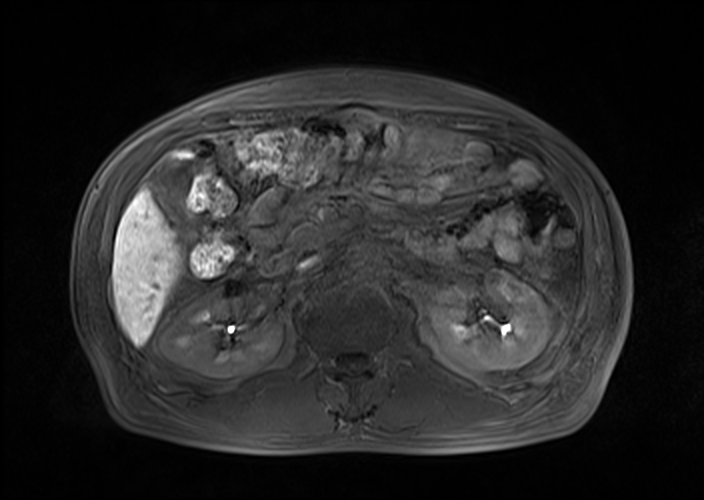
Preoperative liver MRI, hepatobiliary phase (gadoxetate), axial image.
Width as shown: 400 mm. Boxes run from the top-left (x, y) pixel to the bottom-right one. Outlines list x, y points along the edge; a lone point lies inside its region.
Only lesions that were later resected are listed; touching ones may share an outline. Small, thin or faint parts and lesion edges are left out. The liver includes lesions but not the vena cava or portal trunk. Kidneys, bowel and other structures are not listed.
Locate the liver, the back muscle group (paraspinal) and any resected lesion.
The liver occupies outline 138,194 147,194 151,198 171,234 177,254 177,271 163,294 155,323 141,343 130,337 120,321 112,275 116,234 122,216. The right back muscle group (paraspinal) lies at outline 296,386 309,386 318,398 322,388 337,388 339,395 349,402 349,413 338,411 329,433 293,435 238,435 216,431 209,423 200,421 204,406 261,400. The left back muscle group (paraspinal) lies at (416, 407).